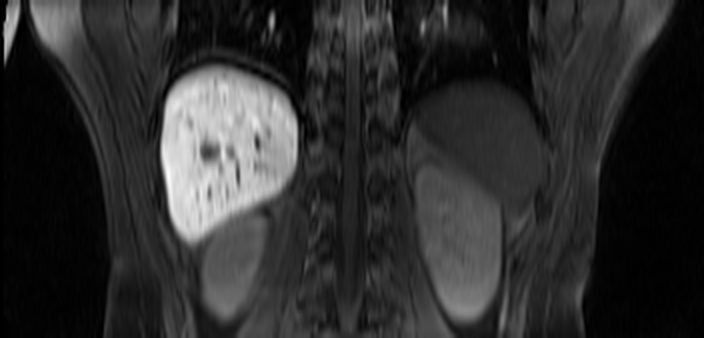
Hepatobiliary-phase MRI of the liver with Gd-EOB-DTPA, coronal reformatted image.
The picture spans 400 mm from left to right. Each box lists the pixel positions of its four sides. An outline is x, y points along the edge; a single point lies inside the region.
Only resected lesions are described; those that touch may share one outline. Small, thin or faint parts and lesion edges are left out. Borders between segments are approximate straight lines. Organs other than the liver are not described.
Segment VI is seen at (204, 190). Segment VII lies at (220, 109).
No resected lesion lies on this slice.